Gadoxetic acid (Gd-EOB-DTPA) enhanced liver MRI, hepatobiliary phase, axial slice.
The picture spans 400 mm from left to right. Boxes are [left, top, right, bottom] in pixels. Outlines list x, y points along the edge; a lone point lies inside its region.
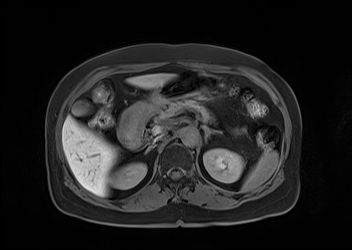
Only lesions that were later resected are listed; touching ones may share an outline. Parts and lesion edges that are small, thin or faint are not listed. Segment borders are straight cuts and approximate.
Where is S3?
[128, 73, 173, 88].
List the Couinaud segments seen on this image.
S3, S5 and S6.
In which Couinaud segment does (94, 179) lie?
S6.
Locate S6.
Outline 112,160 113,160 112,164 106,174 106,193 104,195 98,195 84,187 74,174 74,172.